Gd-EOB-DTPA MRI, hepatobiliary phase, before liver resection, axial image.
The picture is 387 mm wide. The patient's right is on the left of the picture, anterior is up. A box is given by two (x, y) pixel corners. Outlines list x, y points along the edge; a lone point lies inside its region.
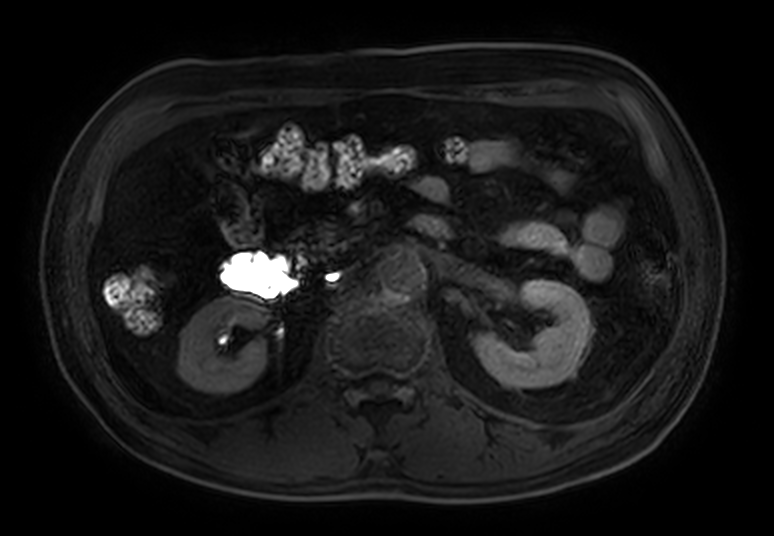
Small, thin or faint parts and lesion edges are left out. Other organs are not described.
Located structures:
- Right paraspinal musculature: (210, 390)-(369, 477)
- Left paraspinal musculature: (386, 394)-(551, 477)